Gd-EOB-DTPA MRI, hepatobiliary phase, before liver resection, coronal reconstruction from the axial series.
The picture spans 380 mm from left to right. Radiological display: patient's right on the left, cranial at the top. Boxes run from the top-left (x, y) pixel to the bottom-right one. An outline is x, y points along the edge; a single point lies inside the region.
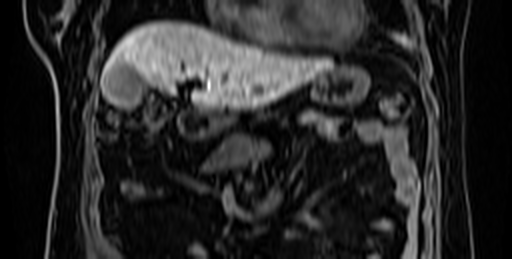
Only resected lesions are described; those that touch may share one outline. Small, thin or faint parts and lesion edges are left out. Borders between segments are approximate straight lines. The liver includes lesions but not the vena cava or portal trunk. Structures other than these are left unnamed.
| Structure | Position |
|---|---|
| liver | (104, 20) to (333, 108) |
This slice passes through no resected lesion.